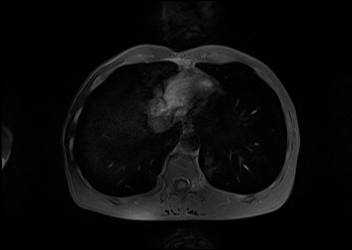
Gadoxetic acid (Gd-EOB-DTPA) enhanced liver MRI, hepatobiliary phase: 7 axial images, cranial to caudal.
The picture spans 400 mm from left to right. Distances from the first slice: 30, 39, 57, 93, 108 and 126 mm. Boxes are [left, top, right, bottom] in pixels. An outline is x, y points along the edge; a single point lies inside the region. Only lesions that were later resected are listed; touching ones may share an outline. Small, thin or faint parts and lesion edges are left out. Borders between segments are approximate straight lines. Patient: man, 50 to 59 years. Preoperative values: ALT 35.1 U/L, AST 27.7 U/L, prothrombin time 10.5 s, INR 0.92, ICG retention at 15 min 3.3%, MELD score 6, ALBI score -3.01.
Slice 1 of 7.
Seen here: S2 and S4.
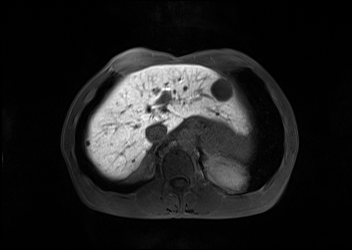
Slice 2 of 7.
Seen here: S1, S2, S4, S7 and S8. Liver lesion at [210, 78, 232, 102], located in S2, 29 mm across on this slice, darker than the surrounding parenchyma.
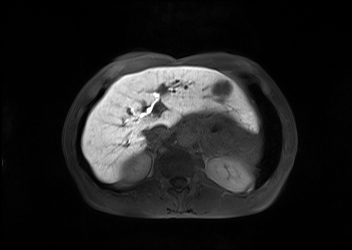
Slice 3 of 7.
Seen here: S1, S3, S4, S7 and S8. Liver lesion at [211, 79, 232, 97], located in S3, 26 mm across on this slice, darker than the surrounding parenchyma.
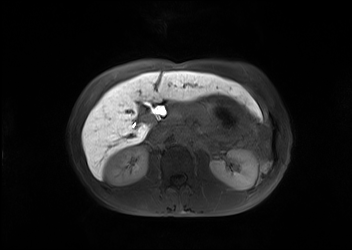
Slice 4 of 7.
Seen here: S3, S4, S5 and S6.
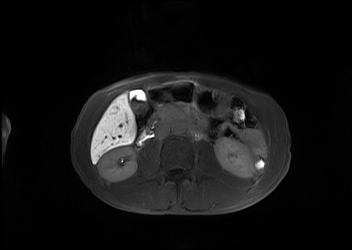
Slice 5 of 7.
Seen here: the liver.
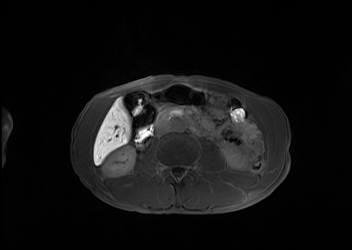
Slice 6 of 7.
Seen here: the liver.
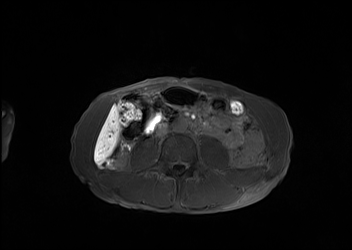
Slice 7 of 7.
Seen here: the liver.
Summary: liver lesion in S2, extending into S3, up to 29 mm across; later resected. Pathology result on record: hepatocellular carcinoma. Pathology of the surrounding liver: fibrosis or cirrhosis.
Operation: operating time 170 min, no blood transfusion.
No post-hepatectomy liver failure of grade B or C was recorded.